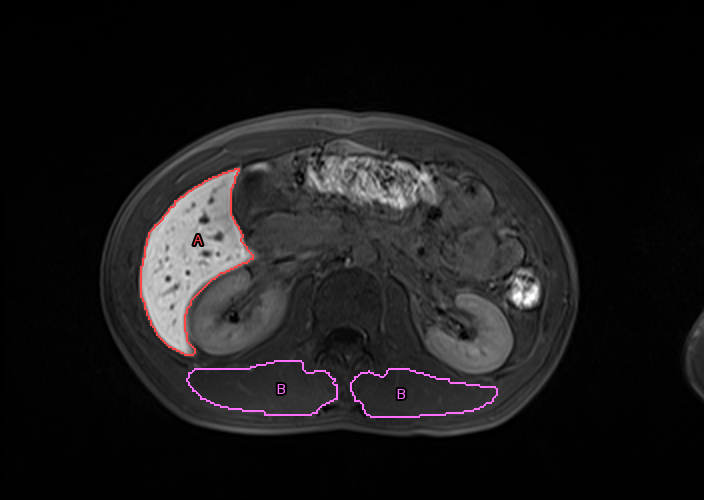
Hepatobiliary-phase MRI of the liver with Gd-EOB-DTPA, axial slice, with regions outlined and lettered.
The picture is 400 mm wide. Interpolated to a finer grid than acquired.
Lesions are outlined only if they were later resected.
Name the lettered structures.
A: liver
B: paraspinal muscle group